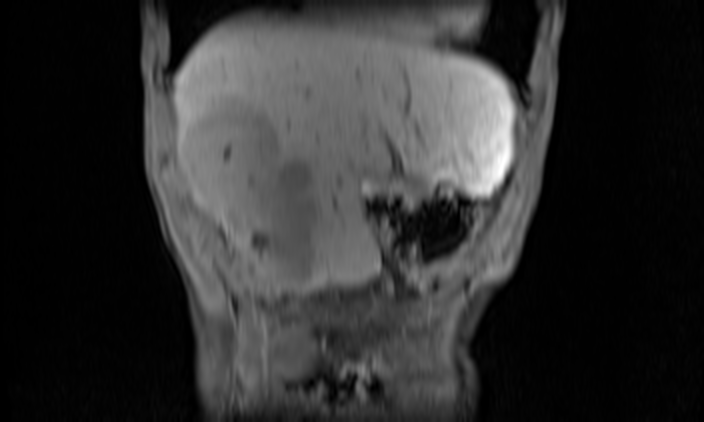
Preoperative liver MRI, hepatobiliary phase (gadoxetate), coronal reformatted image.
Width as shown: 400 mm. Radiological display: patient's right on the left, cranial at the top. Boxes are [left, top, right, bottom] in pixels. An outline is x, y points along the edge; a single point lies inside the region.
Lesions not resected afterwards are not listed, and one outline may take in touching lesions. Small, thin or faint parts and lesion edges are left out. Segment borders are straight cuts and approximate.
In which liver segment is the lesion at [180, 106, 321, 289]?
Segment V, extending into segment IV.
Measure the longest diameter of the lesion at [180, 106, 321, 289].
About 116 mm.
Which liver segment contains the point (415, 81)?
Segment II.
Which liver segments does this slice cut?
Segments II, III, IV, V and VIII.
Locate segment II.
Outline 389,42 394,47 420,47 423,53 452,53 455,58 472,58 475,63 482,63 485,69 500,74 511,85 513,93 507,98 515,101 517,109 385,110 384,54.
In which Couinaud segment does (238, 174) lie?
Segment V.